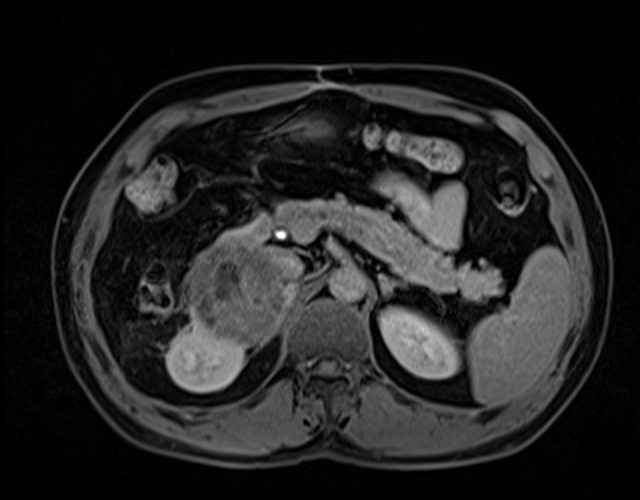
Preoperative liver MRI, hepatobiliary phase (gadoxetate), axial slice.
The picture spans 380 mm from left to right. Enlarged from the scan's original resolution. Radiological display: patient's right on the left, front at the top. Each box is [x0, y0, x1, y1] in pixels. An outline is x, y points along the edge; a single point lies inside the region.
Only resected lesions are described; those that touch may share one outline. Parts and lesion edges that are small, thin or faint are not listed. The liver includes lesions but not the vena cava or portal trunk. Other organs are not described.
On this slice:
- Spleen: outline 548,250 559,254 569,280 569,307 563,331 545,367 525,389 505,401 480,401 472,391 470,336 486,320 503,314 512,305 528,260 538,252
- Right back muscle group (paraspinal): outline 286,382 291,386 292,414 296,413 296,406 304,396 321,402 323,406 323,419 307,432 309,439 305,443 282,443 271,451 240,453 210,445 186,433 188,426 229,420 255,410
- Left back muscle group (paraspinal): outline 368,386 385,386 396,404 427,410 436,420 477,422 485,428 485,433 443,453 388,455 383,447 368,449 344,429 350,423 350,416 346,415 340,423 334,415 340,398 357,398
- Liver lesion: outline 222,236 247,236 261,244 271,252 287,280 287,303 281,323 253,345 230,343 214,337 213,333 198,327 184,307 184,276 192,269 196,256; measuring 68 mm on this slice